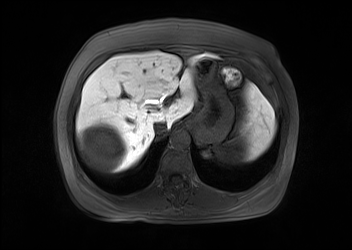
Gd-EOB-DTPA MRI, hepatobiliary phase, before liver resection, transverse slice.
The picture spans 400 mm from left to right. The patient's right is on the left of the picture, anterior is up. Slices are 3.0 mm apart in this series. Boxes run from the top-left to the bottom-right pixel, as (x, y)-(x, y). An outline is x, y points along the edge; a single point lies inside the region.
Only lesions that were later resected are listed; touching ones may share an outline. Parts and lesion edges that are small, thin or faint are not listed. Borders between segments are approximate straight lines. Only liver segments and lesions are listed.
S1 occupies outline (177, 99) (188, 100) (191, 104) (191, 109) (188, 113) (176, 119) (170, 126) (170, 128) (168, 128) (167, 124) (159, 119) (158, 113) (166, 107) (170, 106). S3 lies at outline (203, 53) (212, 53) (224, 59) (207, 57) (195, 63) (191, 72) (193, 86) (195, 87) (195, 101) (194, 106) (192, 108) (192, 104) (188, 99) (181, 98) (179, 81) (188, 66) (188, 60) (193, 56) and outline (248, 81) (251, 81) (257, 87) (273, 108) (275, 116) (275, 134) (263, 152) (252, 160) (245, 160) (249, 150) (249, 142) (242, 132) (246, 116) (244, 91). S4 lies at outline (156, 52) (164, 52) (174, 55) (182, 61) (175, 90) (168, 95) (149, 98) (126, 55) (141, 55) (142, 53). S7 lies at outline (79, 103) (151, 129) (153, 136) (141, 157) (127, 167) (111, 172) (101, 172) (90, 167) (81, 157) (75, 141) (75, 122). S8 occupies outline (118, 55) (126, 56) (158, 116) (158, 120) (152, 123) (152, 129) (80, 102) (81, 90) (88, 77) (106, 61). The liver lesion lies at outline (102, 123) (107, 123) (113, 126) (119, 132) (126, 147) (126, 152) (121, 165) (111, 172) (101, 172) (90, 167) (83, 159) (77, 147) (77, 137) (85, 127), in S7, longest diameter 61 mm here, darker than the surrounding parenchyma.